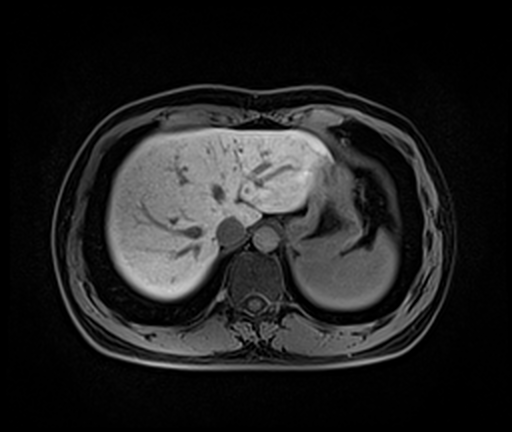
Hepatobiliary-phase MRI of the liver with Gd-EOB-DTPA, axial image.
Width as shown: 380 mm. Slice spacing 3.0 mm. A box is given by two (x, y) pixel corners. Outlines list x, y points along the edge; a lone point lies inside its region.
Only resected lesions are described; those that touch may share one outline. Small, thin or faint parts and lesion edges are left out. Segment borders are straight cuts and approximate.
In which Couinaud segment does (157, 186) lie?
Segment VIII (right anterior section, superior).
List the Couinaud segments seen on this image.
Segments I, II, IV, VII and VIII.
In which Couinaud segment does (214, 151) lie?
Segment IV (left medial section).